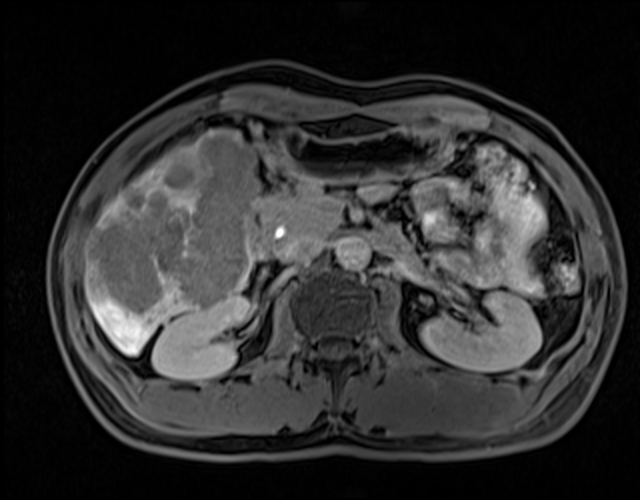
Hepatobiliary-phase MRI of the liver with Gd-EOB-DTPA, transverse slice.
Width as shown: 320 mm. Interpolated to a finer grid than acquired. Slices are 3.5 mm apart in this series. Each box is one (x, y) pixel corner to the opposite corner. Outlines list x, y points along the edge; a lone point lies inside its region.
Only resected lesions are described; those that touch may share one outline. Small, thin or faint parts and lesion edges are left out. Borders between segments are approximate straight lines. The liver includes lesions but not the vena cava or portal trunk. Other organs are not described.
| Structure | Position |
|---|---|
| liver | (84, 130) to (263, 351) |
| right paraspinal muscle group | (142, 376) to (327, 433) |
| left paraspinal muscle group | (346, 356) to (527, 437) |
| focal liver lesion | (84, 130) to (263, 319); lying in segment V, extending into segment VI; measuring 112 mm on this slice; darker than the surrounding parenchyma |